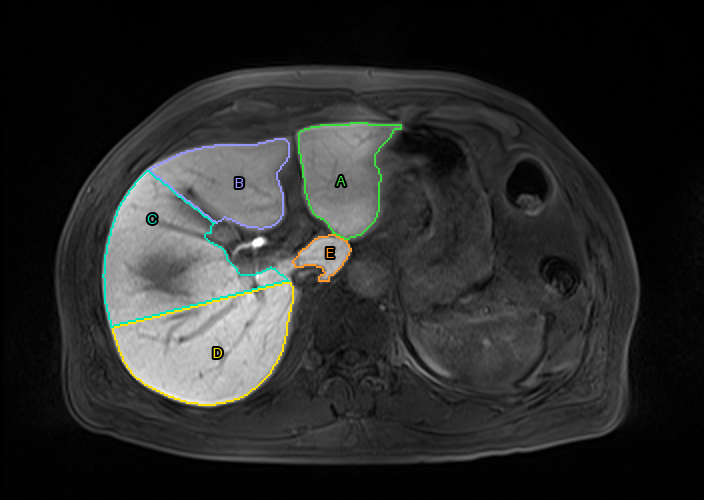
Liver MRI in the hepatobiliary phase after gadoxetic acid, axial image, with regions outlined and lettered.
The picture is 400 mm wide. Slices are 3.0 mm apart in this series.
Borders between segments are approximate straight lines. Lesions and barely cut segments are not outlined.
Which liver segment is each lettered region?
A: Couinaud segment III
B: Couinaud segment IV
C: Couinaud segment V
D: Couinaud segment VI
E: Couinaud segment I